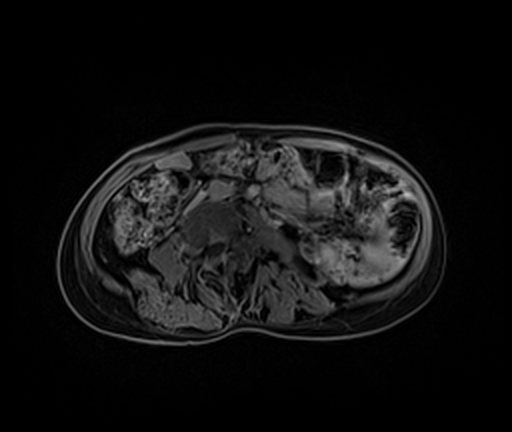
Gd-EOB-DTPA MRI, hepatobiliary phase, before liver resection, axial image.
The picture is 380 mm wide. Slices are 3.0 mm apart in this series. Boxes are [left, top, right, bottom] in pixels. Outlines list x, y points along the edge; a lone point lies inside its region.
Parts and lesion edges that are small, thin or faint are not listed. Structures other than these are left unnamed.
The right paraspinal muscle group (erector spinae) occupies outline 196,284 211,288 221,298 221,329 172,329 165,323 138,315 138,298 147,296 148,290 165,292 172,300 181,298 186,304 201,304. The left paraspinal muscle group (erector spinae) lies at outline 268,262 275,262 279,273 287,274 302,292 306,288 319,290 333,300 335,309 329,315 316,315 296,307 293,323 268,321 267,303 261,311 250,311 256,270.